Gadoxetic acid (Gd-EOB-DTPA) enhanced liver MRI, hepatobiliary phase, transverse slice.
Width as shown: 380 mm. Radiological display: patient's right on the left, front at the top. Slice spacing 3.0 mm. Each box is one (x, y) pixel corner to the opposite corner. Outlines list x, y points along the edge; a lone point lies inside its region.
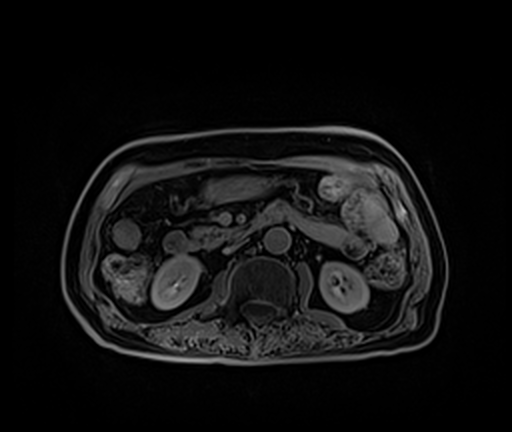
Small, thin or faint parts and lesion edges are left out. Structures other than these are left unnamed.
The right back muscle group (paraspinal) occupies outline 216,318 225,318 230,326 237,328 245,338 247,347 243,351 172,351 167,347 160,347 150,337 152,328 181,326 188,320 209,322. Left back muscle group (paraspinal): outline 298,320 307,320 324,328 351,332 355,334 355,339 353,343 333,351 278,351 264,347 270,336 279,334.